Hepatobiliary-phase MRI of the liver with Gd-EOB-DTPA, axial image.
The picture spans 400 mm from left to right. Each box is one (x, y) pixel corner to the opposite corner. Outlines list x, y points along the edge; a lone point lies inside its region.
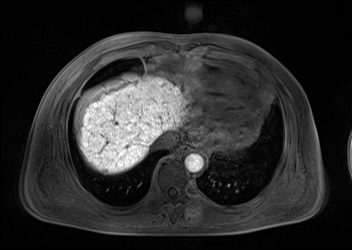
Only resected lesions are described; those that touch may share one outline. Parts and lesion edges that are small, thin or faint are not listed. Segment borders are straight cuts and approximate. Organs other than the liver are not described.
Couinaud segment II occupies outline 156,78 163,79 177,87 191,103 187,117 173,129 165,128. Couinaud segment IV occupies outline 155,78 164,125 164,129 160,133 104,97 129,85 135,85. Couinaud segment VII is seen at outline 145,147 149,147 149,149 141,161 120,172 114,173 106,173 96,170 85,156. Couinaud segment VIII lies at outline 102,98 105,98 158,132 158,137 149,146 85,155 80,147 84,112 91,103 99,101.
No lesion that was later resected is cut by this slice.